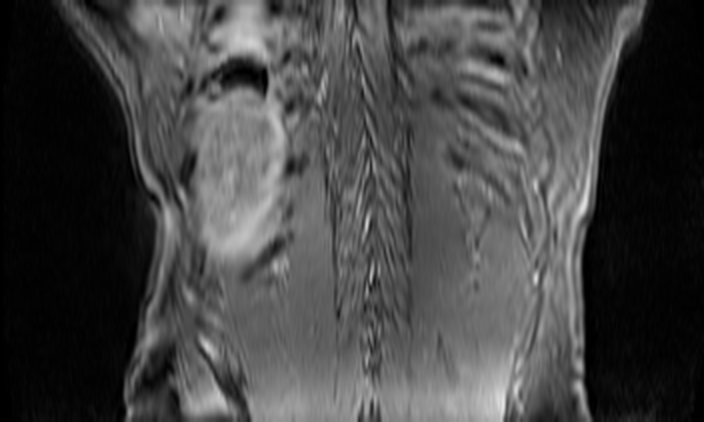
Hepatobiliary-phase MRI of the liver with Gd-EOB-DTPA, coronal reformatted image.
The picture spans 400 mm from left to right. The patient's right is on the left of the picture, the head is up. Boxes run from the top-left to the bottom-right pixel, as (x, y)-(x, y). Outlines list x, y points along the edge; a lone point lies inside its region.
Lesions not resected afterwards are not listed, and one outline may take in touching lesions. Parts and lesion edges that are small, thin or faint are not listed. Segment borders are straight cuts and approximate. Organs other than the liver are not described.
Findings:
- S7: (192, 90)-(283, 242)